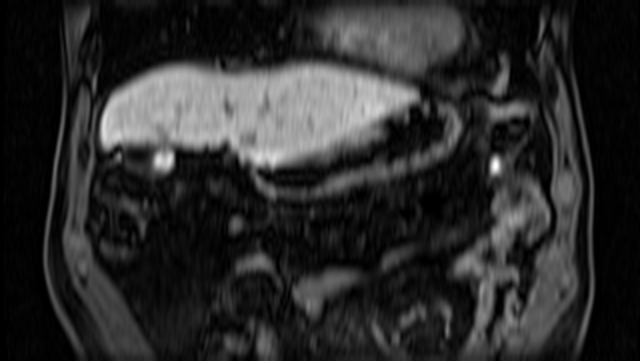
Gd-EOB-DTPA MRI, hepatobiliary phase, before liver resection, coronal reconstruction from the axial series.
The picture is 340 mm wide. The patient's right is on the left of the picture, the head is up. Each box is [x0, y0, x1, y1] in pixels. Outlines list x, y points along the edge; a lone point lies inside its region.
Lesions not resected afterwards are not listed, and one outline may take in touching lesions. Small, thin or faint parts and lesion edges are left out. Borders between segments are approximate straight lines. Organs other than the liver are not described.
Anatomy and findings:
- Couinaud segment II: outline 293,62 342,62 345,68 372,68 400,79 403,85 414,85 421,100 375,117 368,129 345,134 342,140 232,140 233,135 256,130 282,105 282,91 292,88
- Couinaud segment III: outline 228,141 333,141 335,150 315,151 312,157 301,157 298,163 245,163 242,157 234,156
- Couinaud segment IV: outline 165,62 192,62 209,73 291,68 291,88 281,91 281,105 256,129 233,134 224,146 181,146 178,140 127,140 124,146 115,146 114,91 135,73 162,68
- Couinaud segment VIII: outline 107,96 113,96 113,145 110,151 105,147 101,151 98,145 98,125 102,122 102,102 106,101
This slice passes through no resected lesion.